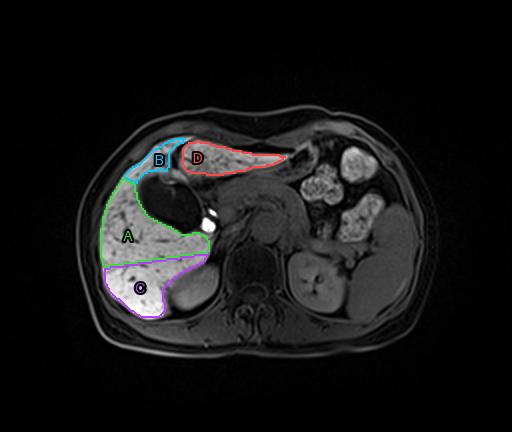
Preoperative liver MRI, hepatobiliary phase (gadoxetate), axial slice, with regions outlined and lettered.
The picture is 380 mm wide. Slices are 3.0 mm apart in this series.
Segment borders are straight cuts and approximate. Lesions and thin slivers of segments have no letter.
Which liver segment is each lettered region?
A: segment 5
B: segment 4
C: segment 6
D: segment 3